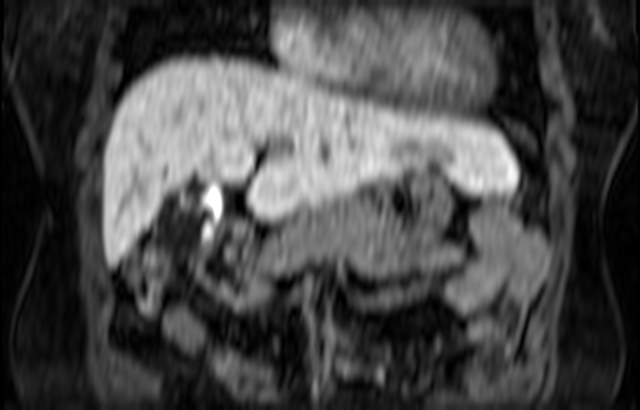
Gd-EOB-DTPA MRI, hepatobiliary phase, before liver resection, coronal reformat.
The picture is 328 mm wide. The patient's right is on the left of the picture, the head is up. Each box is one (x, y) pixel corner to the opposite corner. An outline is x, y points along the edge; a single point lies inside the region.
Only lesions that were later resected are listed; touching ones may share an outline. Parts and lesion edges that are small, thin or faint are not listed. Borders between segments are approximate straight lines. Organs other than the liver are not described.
Segment II is seen at outline 329,95 352,96 355,103 392,103 395,109 466,109 479,123 492,123 495,130 504,130 508,143 515,145 513,156 284,156 285,150 294,150 308,135 318,97. Segment III occupies outline 279,157 518,157 525,169 512,197 467,197 456,183 433,177 417,163 402,177 375,177 334,204 311,204 304,218 261,224 244,203 246,186. Segment IV occupies outline 220,55 268,62 277,75 304,75 329,94 317,97 303,141 285,149 276,163 265,163 258,177 194,183 180,151 192,150 218,114. Segment V occupies outline 105,157 180,157 193,179 193,183 170,184 167,196 161,199 159,217 149,220 143,237 130,252 123,254 118,265 107,265 104,258. Segment VIII occupies outline 169,55 219,55 215,66 221,69 221,80 213,104 217,114 211,117 209,128 192,149 181,149 179,156 103,157 102,145 122,90 128,89 145,68 166,62.
This slice passes through no resected lesion.